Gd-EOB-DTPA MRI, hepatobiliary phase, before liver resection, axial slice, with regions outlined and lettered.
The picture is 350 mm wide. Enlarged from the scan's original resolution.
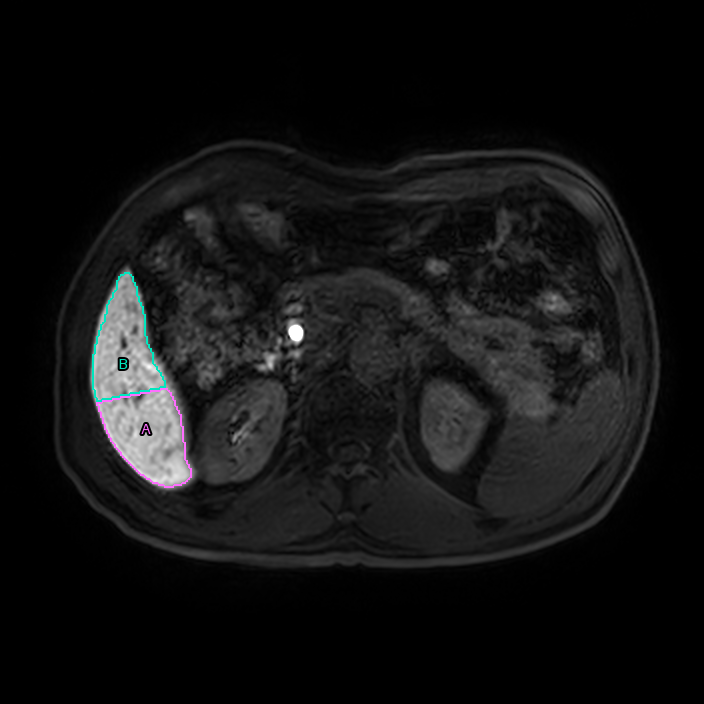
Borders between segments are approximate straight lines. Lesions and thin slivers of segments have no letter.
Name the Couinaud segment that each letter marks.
A: Couinaud segment VI
B: Couinaud segment V